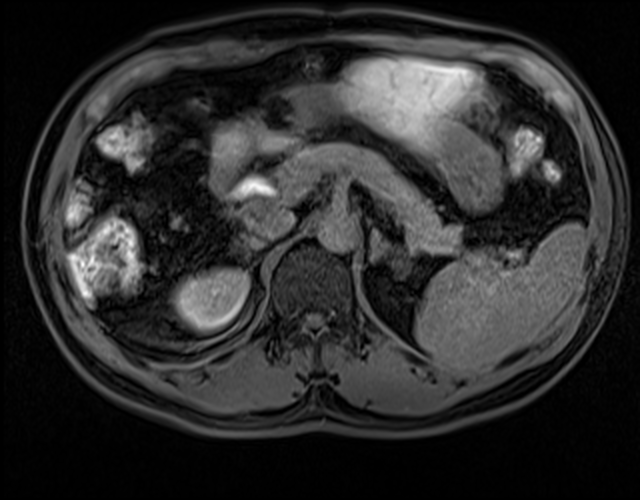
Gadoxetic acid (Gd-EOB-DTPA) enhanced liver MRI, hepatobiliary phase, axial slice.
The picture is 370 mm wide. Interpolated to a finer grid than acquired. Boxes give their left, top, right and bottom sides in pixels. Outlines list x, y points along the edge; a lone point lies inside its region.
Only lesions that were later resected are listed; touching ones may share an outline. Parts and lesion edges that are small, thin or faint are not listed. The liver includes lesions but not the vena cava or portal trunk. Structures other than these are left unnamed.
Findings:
- Liver: left=346, top=60, right=473, bottom=141
- Spleen: left=418, top=226, right=583, bottom=363